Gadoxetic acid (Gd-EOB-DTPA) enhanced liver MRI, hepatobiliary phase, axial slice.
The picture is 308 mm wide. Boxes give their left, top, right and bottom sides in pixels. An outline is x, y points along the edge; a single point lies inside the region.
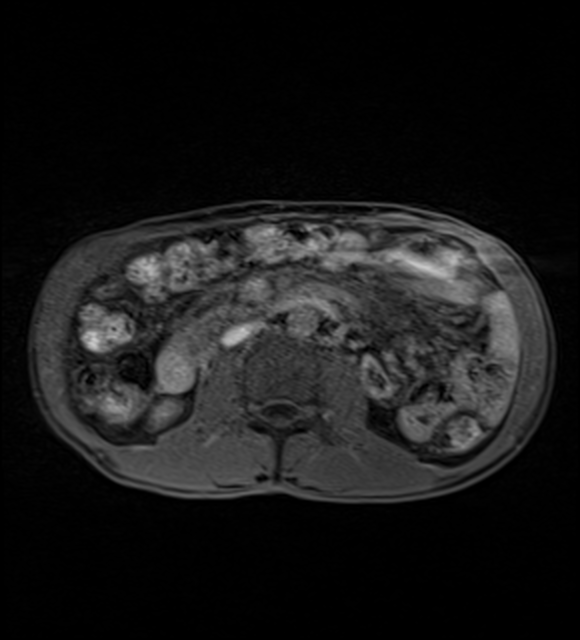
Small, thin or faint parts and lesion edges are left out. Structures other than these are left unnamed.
Right back muscle group (paraspinal): (238, 459). Left back muscle group (paraspinal): outline (298, 440) (319, 440) (332, 448) (340, 442) (393, 448) (417, 460) (431, 474) (431, 479) (427, 483) (385, 491) (308, 485) (284, 469) (286, 456).